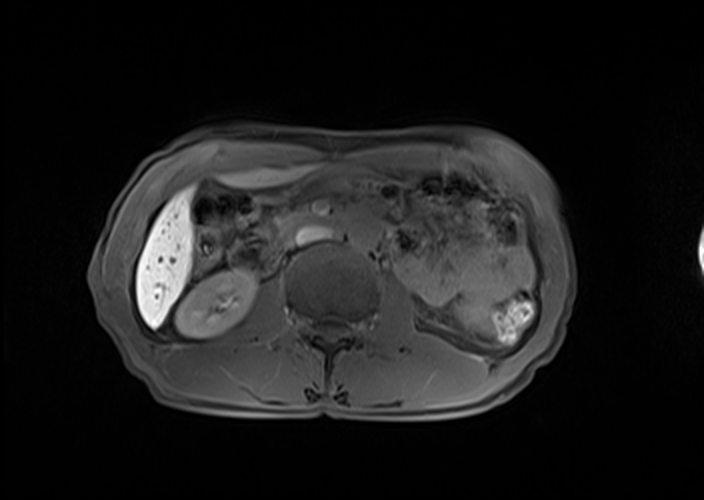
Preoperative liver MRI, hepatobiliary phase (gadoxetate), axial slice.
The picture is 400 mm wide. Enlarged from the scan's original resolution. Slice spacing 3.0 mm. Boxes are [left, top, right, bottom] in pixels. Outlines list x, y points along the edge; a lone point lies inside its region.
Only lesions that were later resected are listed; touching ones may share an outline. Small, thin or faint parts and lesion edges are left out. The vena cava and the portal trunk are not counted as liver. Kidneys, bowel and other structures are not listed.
The liver occupies [136, 182, 197, 329]. Right paraspinal musculature: [172, 348, 323, 405]. The left paraspinal musculature lies at [332, 350, 481, 405].
No resected lesion lies on this slice.